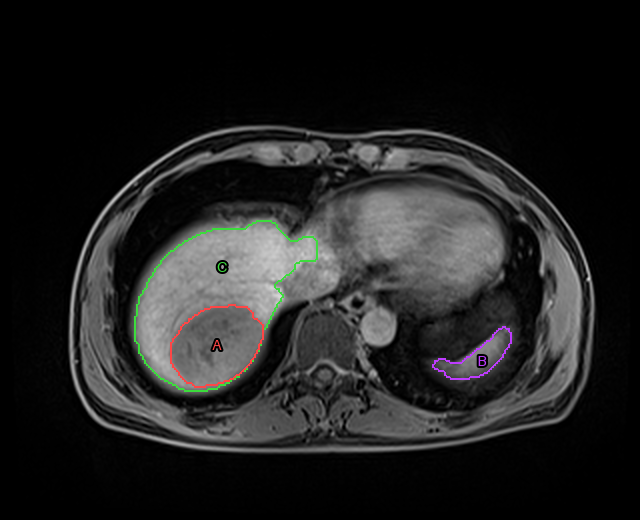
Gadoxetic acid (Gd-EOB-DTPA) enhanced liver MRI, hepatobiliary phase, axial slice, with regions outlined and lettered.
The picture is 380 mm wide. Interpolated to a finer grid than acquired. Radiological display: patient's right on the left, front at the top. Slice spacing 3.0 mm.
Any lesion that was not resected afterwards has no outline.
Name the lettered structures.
A: lesion (later resected)
B: spleen
C: liver